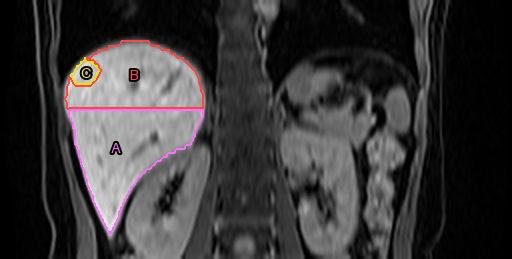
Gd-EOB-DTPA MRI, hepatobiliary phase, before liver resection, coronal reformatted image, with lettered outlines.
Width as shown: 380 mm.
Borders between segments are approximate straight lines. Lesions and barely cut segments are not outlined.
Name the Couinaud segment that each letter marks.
A: segment VI
B: segment VII
C: segment VIII